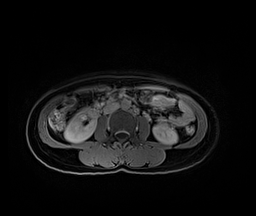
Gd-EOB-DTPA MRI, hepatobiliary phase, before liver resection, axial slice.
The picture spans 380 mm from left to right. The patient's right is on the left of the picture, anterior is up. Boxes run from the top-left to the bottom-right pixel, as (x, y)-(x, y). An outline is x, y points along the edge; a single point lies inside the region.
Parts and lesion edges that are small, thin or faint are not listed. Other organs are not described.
{"right paraspinal muscle group (erector spinae)": "outline (93, 146) (101, 146) (105, 149) (108, 147) (112, 148) (114, 146) (117, 147) (120, 150) (120, 155) (118, 157) (117, 162) (114, 163) (111, 166) (104, 166) (98, 163) (94, 163) (93, 166) (86, 165) (79, 159) (79, 153)", "left paraspinal muscle group (erector spinae)": "outline (129, 147) (157, 148) (163, 150) (166, 156) (162, 162) (155, 164) (153, 166) (151, 166) (148, 162) (144, 165) (134, 165) (127, 160) (126, 150)"}